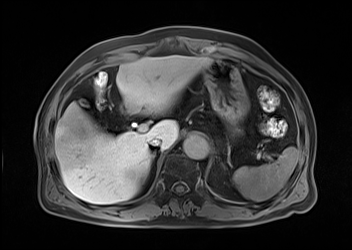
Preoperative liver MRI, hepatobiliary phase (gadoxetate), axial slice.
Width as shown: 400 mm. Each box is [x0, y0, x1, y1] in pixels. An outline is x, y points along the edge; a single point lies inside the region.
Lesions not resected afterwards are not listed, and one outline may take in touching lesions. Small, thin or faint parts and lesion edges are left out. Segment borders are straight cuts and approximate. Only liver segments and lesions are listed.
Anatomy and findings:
- Segment I: [146, 120, 177, 149]
- Segment III: [116, 55, 212, 115]
- Segment V: outline 73,101 82,110 98,131 111,137 116,137 129,131 138,134 145,134 148,140 148,149 61,173 60,164 55,154 54,130 55,126
- Segment VI: outline 147,150 149,150 150,156 149,168 143,182 140,185 140,189 129,200 119,201 112,204 95,204 88,202 75,196 73,193 69,191 60,175 60,174